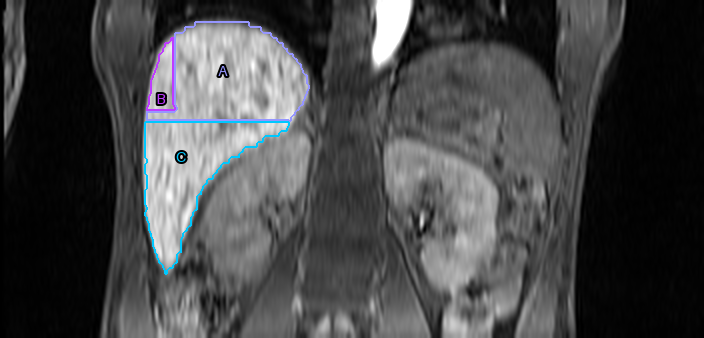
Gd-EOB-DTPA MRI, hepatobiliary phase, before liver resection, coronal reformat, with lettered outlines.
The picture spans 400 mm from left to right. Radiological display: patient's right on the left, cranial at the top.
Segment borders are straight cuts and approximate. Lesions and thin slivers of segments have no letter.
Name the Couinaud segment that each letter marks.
A: S7
B: S8
C: S6